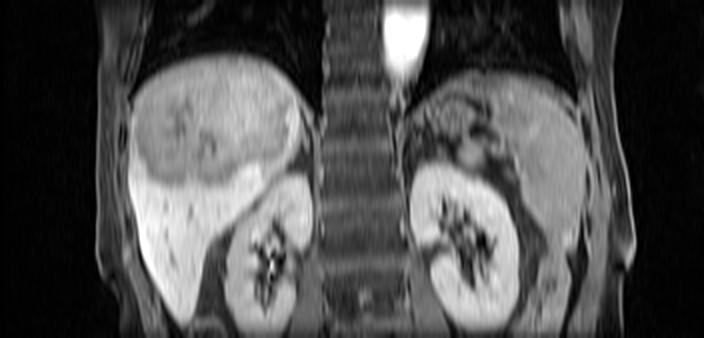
Preoperative liver MRI, hepatobiliary phase (gadoxetate), coronal reformatted image.
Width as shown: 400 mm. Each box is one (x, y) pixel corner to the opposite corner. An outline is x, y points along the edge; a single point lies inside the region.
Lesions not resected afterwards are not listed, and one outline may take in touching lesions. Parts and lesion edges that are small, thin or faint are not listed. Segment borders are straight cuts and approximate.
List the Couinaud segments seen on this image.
Segments V, VI, VII and VIII.
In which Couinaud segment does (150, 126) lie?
Segment VIII (right anterior section, superior).
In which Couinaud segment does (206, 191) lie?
Segment VI (right posterior section, inferior).
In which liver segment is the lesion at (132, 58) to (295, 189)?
Segment VII, extending into segments VI and VIII.
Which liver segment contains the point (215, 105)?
Segment VII (right posterior section, superior).
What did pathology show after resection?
Hepatocellular carcinoma.